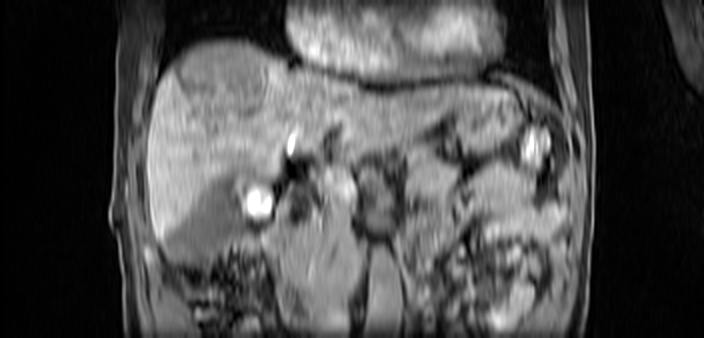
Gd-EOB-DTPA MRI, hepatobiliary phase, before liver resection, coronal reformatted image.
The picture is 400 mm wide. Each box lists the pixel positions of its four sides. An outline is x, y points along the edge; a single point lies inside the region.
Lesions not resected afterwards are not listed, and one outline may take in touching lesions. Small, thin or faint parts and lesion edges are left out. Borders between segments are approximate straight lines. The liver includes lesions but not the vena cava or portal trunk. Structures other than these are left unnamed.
The liver occupies outline (201, 42) (254, 42) (285, 74) (310, 74) (327, 85) (349, 85) (361, 95) (469, 93) (414, 136) (355, 157) (344, 157) (336, 131) (293, 136) (279, 149) (285, 170) (280, 179) (257, 179) (254, 168) (217, 173) (183, 220) (157, 237) (148, 183) (156, 96) (170, 64). The liver lesion is seen at left=174, top=42, right=271, bottom=120, in S8, measuring 58 mm on this slice, hypointense relative to the liver.